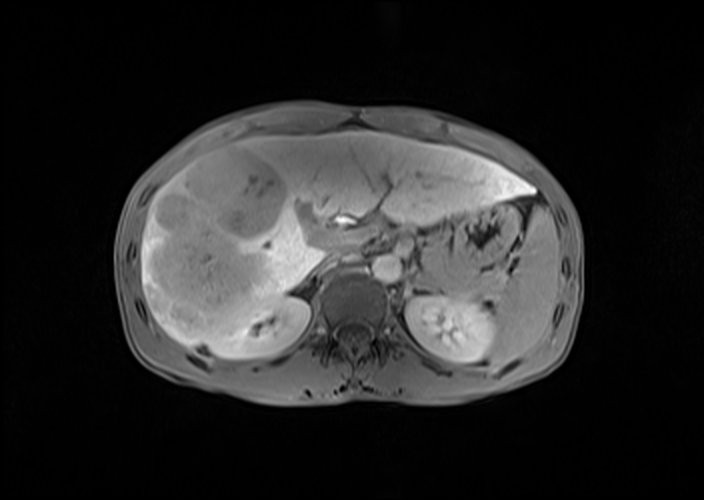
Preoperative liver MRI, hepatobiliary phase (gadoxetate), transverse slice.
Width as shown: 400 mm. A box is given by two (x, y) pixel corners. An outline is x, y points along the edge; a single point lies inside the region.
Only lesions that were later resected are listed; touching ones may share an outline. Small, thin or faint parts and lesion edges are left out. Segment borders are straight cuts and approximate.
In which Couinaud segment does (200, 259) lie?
Segment VI (right posterior section, inferior).
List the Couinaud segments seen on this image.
Segments III, IV, V and VI.
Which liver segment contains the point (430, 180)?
Segment III (left lateral section, inferior).
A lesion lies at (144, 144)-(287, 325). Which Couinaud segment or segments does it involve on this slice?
Segment VI, extending into segment V.
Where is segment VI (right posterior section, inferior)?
Outline (174, 176) (296, 248) (321, 256) (319, 263) (291, 293) (224, 313) (217, 320) (213, 335) (197, 345) (182, 345) (158, 325) (142, 287) (144, 220) (160, 186).